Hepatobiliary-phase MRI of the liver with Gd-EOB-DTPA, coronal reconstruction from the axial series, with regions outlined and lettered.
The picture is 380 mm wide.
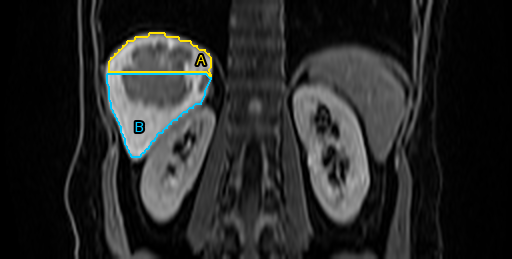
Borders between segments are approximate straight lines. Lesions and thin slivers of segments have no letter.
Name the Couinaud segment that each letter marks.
A: segment VII
B: segment VI